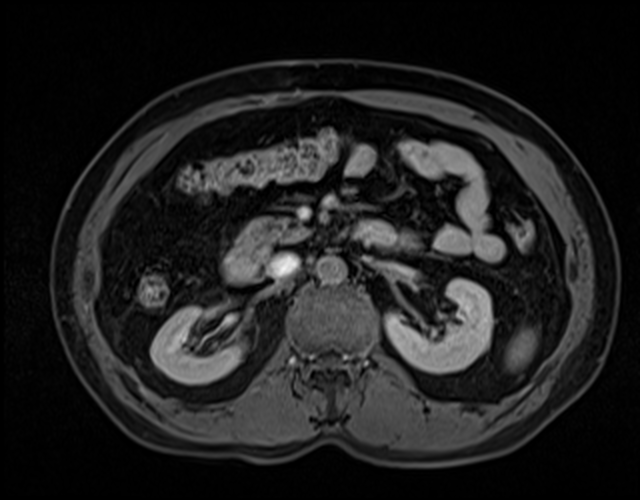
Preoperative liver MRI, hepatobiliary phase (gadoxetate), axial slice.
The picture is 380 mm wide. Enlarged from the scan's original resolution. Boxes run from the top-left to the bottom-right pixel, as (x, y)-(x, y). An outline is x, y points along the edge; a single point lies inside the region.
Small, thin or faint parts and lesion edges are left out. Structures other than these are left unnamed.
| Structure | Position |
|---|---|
| spleen | outline (524, 332) (533, 334) (533, 337) (535, 338) (535, 341) (531, 346) (531, 355) (529, 356) (527, 363) (524, 363) (523, 365) (514, 365) (513, 363) (510, 363) (508, 354) (510, 353) (512, 346) (516, 343) (516, 340) |
| right paraspinal muscle group (erector spinae) | outline (280, 380) (291, 386) (294, 398) (304, 390) (311, 390) (319, 398) (319, 417) (312, 415) (309, 418) (311, 437) (296, 437) (281, 443) (220, 441) (211, 435) (186, 431) (172, 423) (182, 410) (227, 410) |
| left paraspinal muscle group (erector spinae) | outline (368, 372) (385, 376) (419, 402) (424, 414) (432, 410) (471, 412) (485, 422) (485, 427) (451, 449) (394, 449) (387, 443) (362, 443) (346, 429) (350, 414) (338, 413) (336, 400) (342, 390) (361, 390) |